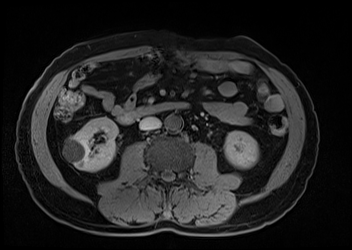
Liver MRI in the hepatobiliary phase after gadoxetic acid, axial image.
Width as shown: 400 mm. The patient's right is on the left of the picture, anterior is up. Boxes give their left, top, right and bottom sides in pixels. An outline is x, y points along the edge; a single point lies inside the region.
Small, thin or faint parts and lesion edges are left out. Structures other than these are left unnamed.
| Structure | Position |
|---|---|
| right paraspinal musculature | left=100, top=186, right=160, bottom=224 |
| left paraspinal musculature | left=173, top=190, right=234, bottom=224 |